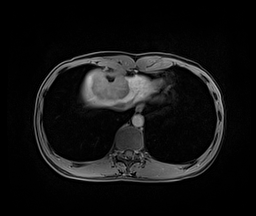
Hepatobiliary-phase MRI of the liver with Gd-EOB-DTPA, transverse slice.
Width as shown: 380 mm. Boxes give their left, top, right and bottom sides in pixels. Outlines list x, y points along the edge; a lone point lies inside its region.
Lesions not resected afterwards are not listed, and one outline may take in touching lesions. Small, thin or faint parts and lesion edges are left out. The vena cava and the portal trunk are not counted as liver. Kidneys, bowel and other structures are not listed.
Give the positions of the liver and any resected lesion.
Liver: outline (96, 70) (102, 72) (108, 82) (113, 82) (118, 75) (125, 78) (142, 76) (155, 84) (155, 90) (153, 91) (148, 97) (136, 101) (134, 101) (132, 99) (126, 101) (117, 100) (110, 105) (90, 105) (84, 99) (82, 90) (87, 76) (91, 72). Focal liver lesion: outline (95, 73) (103, 76) (108, 82) (113, 82) (118, 75) (124, 77) (128, 81) (129, 92) (124, 97) (117, 99) (98, 98) (92, 91) (92, 77), 61 mm across on this slice.